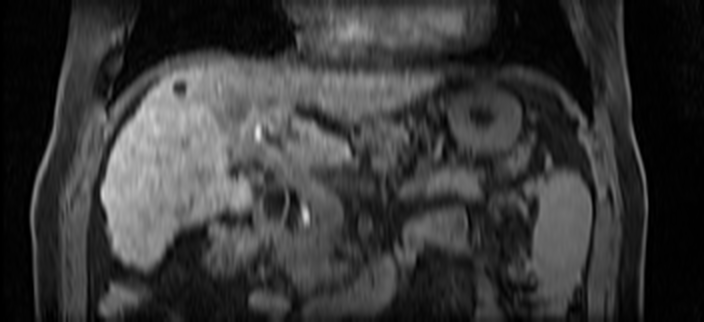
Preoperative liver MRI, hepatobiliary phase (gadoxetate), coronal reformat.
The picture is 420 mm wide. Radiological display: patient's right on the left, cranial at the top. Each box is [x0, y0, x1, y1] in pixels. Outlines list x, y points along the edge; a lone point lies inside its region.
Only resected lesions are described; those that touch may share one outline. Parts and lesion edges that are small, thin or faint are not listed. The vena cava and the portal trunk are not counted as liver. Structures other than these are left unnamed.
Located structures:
- Liver: outline 209,55 322,75 440,70 441,79 402,105 374,105 354,125 313,105 297,110 349,147 350,160 324,170 288,154 296,132 285,121 239,130 227,174 249,182 249,209 223,205 181,220 154,266 127,266 106,230 108,157 154,86
- Spleen: outline 553,176 576,176 579,184 585,187 589,207 585,255 579,262 573,290 560,301 542,295 536,275 536,257 532,255 532,237 536,235 540,215 542,187